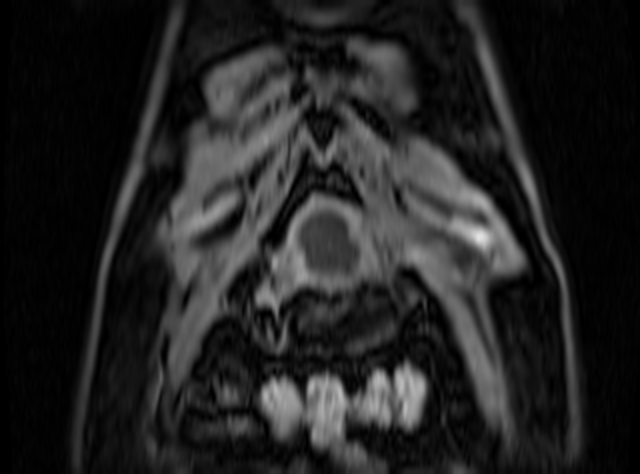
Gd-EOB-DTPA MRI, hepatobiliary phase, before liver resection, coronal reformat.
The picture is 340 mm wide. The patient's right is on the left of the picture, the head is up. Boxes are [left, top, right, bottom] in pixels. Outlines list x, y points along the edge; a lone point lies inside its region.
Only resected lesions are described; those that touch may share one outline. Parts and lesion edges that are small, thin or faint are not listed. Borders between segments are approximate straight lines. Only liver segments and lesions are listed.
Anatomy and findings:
- Segment III (left lateral section, inferior): outline 313,198 350,204 373,238 373,248 381,251 379,268 361,275 358,289 279,289 274,281 280,268 274,258 284,248 286,225 300,205 310,204
- Liver lesion: outline 317,204 338,204 341,215 349,218 349,241 358,244 361,251 356,289 312,288 302,251 294,245 298,225; located in segment III; longest diameter 50 mm here; hypointense relative to the liver